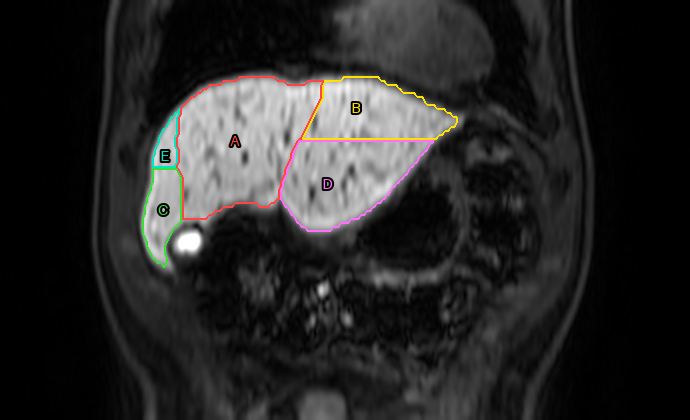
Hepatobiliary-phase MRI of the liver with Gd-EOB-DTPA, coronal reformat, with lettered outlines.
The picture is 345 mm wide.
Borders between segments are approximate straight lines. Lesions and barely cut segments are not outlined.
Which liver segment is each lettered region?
A: segment IV (left medial section)
B: segment II (left lateral section, superior)
C: segment V (right anterior section, inferior)
D: segment III (left lateral section, inferior)
E: segment VIII (right anterior section, superior)